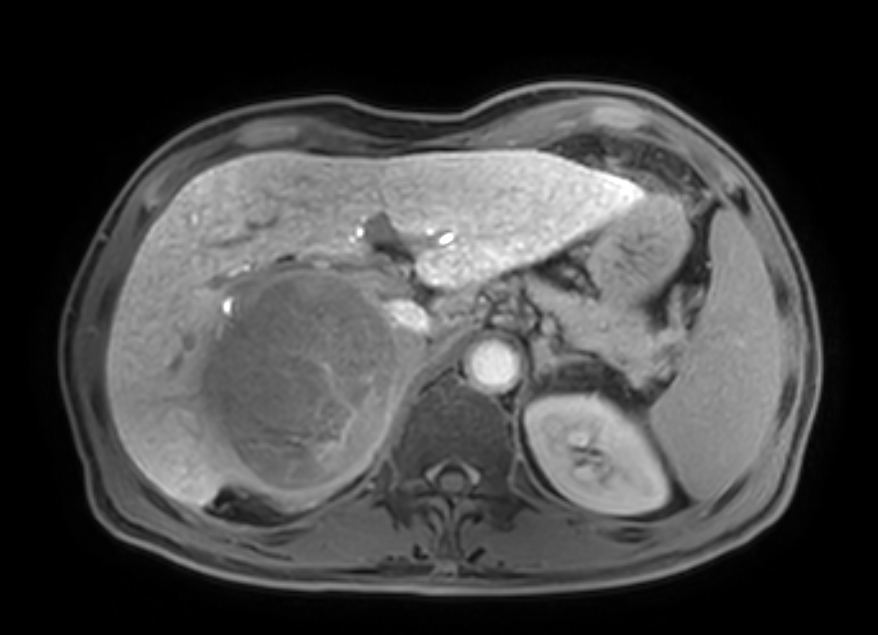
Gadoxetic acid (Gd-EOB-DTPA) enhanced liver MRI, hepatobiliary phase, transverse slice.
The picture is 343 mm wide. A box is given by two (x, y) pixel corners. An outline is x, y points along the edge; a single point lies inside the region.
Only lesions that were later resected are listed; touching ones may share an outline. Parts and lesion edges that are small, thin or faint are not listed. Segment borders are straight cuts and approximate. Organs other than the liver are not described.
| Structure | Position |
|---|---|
| S1 | (405, 312) |
| S3 | outline (508, 148) (555, 154) (644, 191) (487, 279) (458, 287) (425, 284) (384, 208) (379, 159) |
| S4 | outline (303, 152) (378, 159) (385, 211) (363, 217) (359, 244) (349, 256) (303, 254) (211, 169) (233, 159) |
| S5 | outline (209, 169) (302, 254) (273, 259) (245, 274) (235, 296) (247, 296) (287, 274) (327, 273) (354, 287) (385, 314) (401, 357) (113, 336) (113, 308) (143, 231) (180, 186) |
| S6 | outline (112, 336) (400, 358) (393, 383) (394, 428) (382, 456) (367, 470) (323, 492) (267, 497) (235, 487) (221, 489) (203, 507) (176, 502) (135, 464) (117, 431) (108, 393) |
| hepatic lesion | (212, 274)-(401, 491); lying in S6, extending into S5; 86 mm across on this slice |